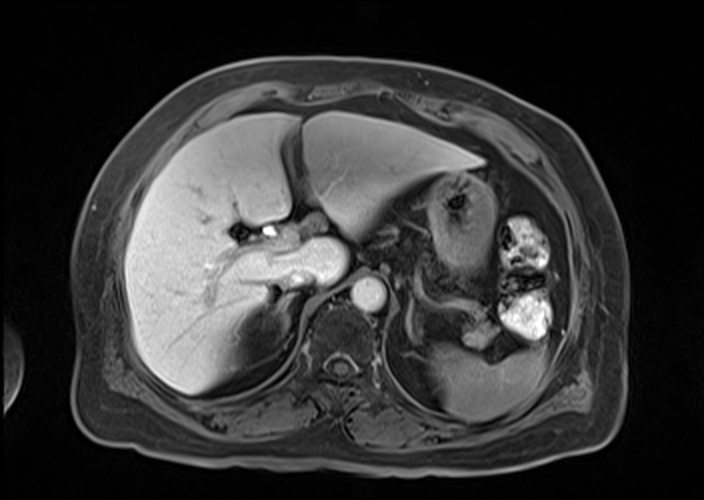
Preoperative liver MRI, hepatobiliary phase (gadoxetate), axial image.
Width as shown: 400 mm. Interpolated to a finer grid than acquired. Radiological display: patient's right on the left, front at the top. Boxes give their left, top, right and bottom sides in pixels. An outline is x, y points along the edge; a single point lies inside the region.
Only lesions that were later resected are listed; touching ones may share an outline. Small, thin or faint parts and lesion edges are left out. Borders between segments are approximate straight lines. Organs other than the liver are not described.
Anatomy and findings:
- Segment I: (326, 259)
- Segment III: (358, 162)
- Segment IV: (246, 152)
- Segment V: (181, 232)
- Segment VI: (183, 331)